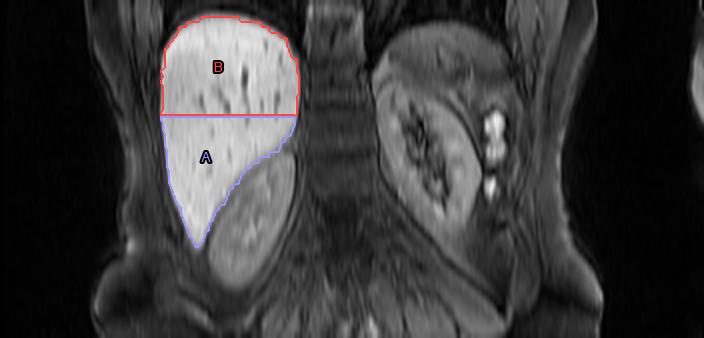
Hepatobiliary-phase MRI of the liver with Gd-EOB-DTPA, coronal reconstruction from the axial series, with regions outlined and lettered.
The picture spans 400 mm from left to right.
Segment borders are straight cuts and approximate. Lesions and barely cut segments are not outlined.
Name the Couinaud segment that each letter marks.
A: Couinaud segment VI
B: Couinaud segment VII